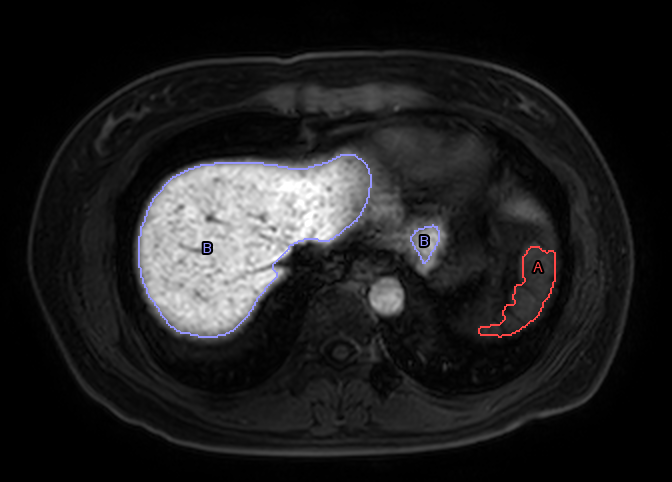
Preoperative liver MRI, hepatobiliary phase (gadoxetate), transverse slice, with lettered outlines.
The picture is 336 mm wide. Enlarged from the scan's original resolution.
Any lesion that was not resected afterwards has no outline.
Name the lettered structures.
A: spleen
B: liver